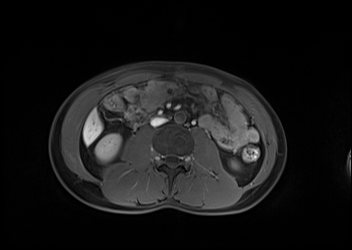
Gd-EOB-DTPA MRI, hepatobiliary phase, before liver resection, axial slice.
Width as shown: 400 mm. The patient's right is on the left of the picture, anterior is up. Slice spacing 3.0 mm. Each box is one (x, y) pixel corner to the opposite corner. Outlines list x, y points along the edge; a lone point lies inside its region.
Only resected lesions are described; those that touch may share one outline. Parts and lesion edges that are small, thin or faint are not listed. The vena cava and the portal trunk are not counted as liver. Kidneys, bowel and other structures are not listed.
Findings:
- Liver: outline 94,107 96,108 98,117 103,124 103,128 87,147 84,141 84,125
- Right back muscle group (paraspinal): outline 152,166 157,174 165,174 168,178 165,197 162,196 148,202 138,200 130,202 114,199 105,192 106,182 125,177 128,174 145,174
- Left back muscle group (paraspinal): outline 196,173 211,177 213,182 218,185 233,188 236,195 231,201 219,205 195,205 175,198 174,196 177,193 174,190 174,183 177,177 180,174 187,177